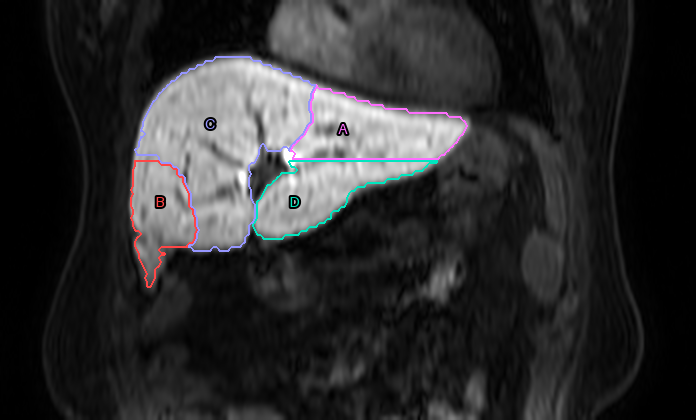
Gadoxetic acid (Gd-EOB-DTPA) enhanced liver MRI, hepatobiliary phase, coronal reformatted image, with lettered outlines.
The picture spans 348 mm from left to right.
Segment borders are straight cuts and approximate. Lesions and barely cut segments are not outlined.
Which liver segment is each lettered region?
A: segment II
B: segment V
C: segment IV
D: segment III